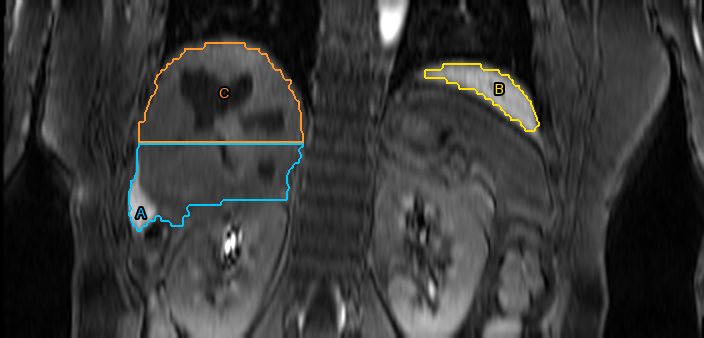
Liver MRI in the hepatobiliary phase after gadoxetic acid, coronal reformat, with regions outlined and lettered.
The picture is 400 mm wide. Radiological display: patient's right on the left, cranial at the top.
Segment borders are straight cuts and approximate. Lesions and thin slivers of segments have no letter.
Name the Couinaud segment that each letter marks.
A: segment VI
B: segment II
C: segment VII